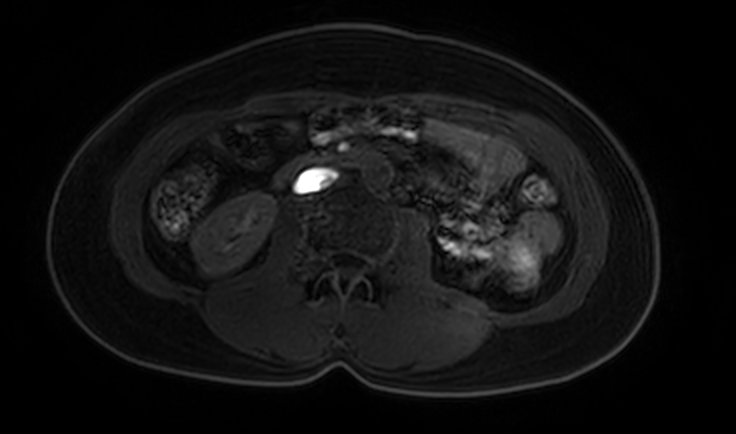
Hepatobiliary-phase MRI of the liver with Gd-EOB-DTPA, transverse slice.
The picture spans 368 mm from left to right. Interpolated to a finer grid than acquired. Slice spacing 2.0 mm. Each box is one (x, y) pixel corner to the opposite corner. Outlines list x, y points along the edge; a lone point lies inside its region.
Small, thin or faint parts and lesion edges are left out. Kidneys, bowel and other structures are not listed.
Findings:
- Right paraspinal muscle group: (206, 266) to (337, 361)
- Left paraspinal muscle group: (348, 288) to (489, 371)